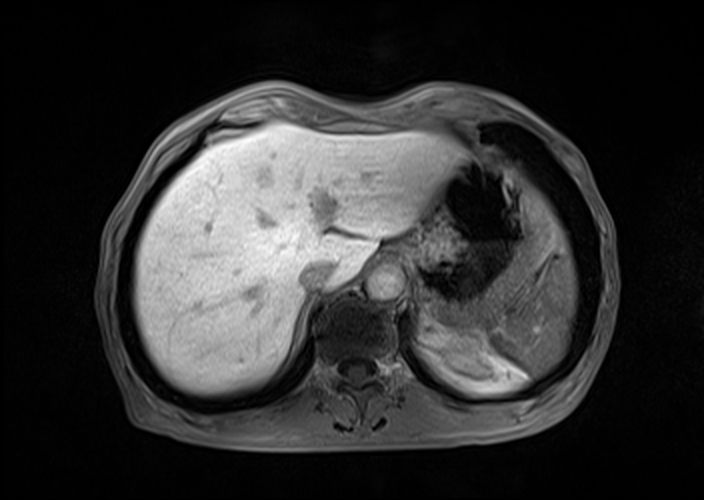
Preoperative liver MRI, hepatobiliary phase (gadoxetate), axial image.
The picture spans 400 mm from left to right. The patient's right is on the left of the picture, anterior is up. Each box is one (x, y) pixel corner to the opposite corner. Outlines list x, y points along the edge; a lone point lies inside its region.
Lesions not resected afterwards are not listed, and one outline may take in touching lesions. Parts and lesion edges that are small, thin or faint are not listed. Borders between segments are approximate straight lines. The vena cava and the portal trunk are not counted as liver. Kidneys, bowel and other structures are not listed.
The liver is seen at (132, 124) to (465, 397). The spleen lies at (498, 266) to (569, 365). The lesion lies at (254, 168) to (269, 189), lying in S4, longest diameter 12 mm here.